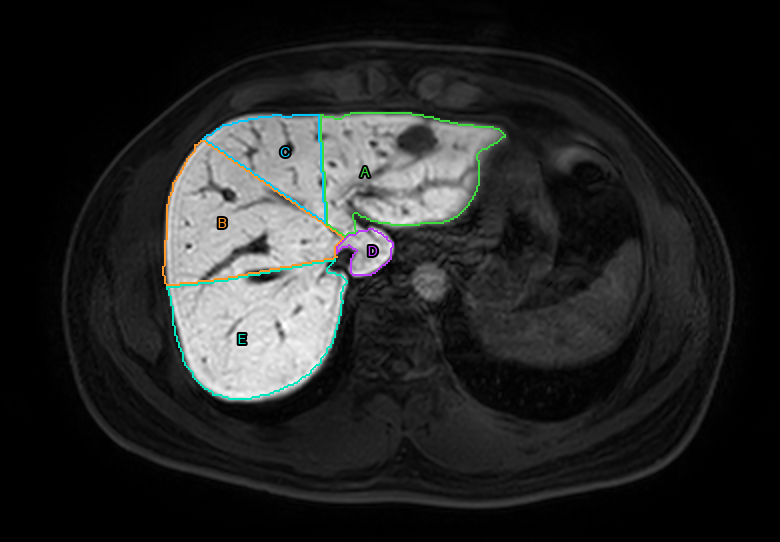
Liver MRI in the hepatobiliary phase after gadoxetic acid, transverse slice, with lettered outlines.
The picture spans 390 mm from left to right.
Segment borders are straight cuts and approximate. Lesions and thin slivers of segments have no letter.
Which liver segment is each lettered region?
A: segment II
B: segment VIII
C: segment IV
D: segment I
E: segment VII